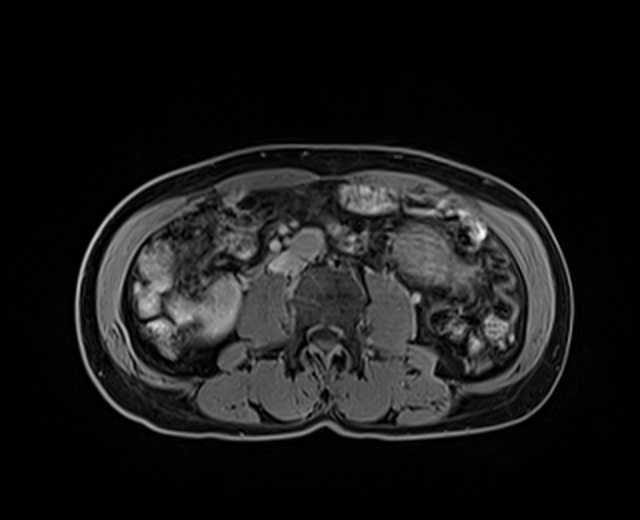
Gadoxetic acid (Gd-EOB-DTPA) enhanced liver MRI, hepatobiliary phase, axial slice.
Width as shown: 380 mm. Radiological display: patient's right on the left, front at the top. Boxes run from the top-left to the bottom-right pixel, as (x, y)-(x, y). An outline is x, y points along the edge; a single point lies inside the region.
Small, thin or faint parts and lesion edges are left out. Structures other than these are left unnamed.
{"right back muscle group (paraspinal)": "(198, 360)-(319, 423)", "left back muscle group (paraspinal)": "(336, 362)-(449, 425)"}